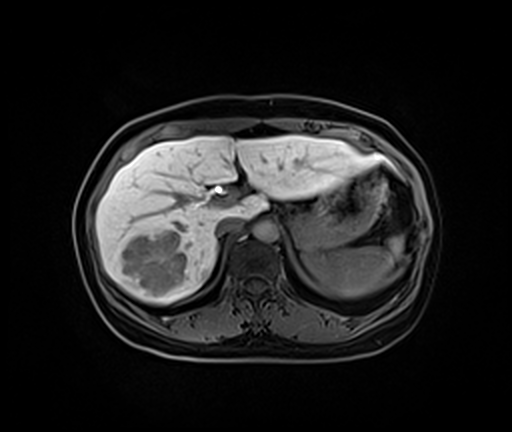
Preoperative liver MRI, hepatobiliary phase (gadoxetate), axial slice.
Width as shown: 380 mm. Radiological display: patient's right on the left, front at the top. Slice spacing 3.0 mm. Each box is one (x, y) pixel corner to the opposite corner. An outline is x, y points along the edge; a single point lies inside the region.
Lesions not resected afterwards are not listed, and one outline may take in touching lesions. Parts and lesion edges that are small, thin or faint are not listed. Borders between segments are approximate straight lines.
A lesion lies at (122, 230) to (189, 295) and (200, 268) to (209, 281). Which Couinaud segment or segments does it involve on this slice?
Segment 7.
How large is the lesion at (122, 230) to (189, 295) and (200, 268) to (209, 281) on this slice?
About 53 mm (largest piece).
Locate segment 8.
Outline 166,142 173,146 203,188 205,203 217,208 223,216 215,227 98,217 98,206 114,176 144,150.
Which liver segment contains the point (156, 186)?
Segment 8.
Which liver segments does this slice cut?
Segments 1, 3, 4, 7 and 8.
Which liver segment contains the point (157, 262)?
Segment 7.
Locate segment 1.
Outline 252,194 261,194 267,200 267,207 263,211 260,211 257,215 254,215 249,219 242,219 241,217 224,217 222,215 224,210 239,204 244,198 247,198.
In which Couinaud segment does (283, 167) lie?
Segment 3.